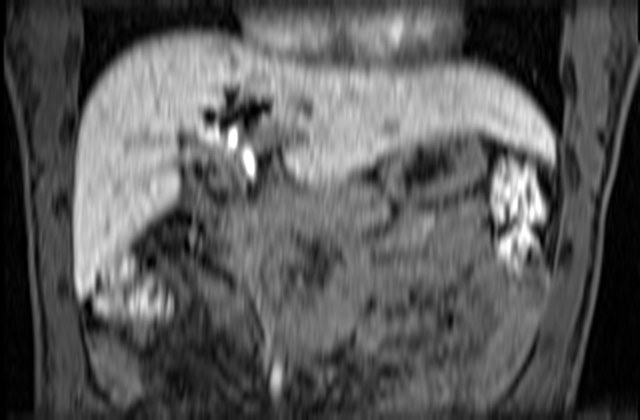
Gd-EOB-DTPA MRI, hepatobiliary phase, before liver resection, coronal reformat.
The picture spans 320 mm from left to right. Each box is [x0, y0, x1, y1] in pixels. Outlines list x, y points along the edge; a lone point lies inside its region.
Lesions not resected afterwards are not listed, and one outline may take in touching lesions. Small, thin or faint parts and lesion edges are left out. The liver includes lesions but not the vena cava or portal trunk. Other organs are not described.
{"liver": "outline 155,35 224,35 299,70 476,63 531,99 551,134 553,159 469,125 389,146 342,181 301,181 286,166 300,134 263,132 262,99 227,90 219,110 205,113 202,132 175,134 175,201 105,258 95,285 79,293 74,197 88,99 113,63"}
No resected lesion lies on this slice.